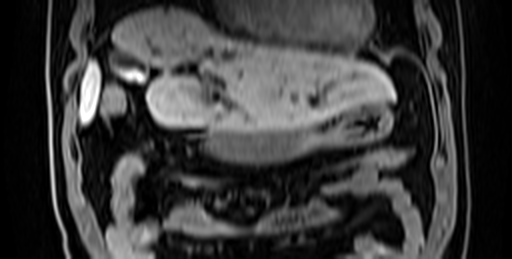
Liver MRI in the hepatobiliary phase after gadoxetic acid, coronal reconstruction from the axial series.
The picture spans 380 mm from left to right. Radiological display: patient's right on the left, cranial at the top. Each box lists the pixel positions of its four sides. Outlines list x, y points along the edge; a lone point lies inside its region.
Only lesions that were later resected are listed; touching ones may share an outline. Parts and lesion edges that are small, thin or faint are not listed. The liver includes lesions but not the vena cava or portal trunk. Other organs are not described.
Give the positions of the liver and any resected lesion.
The liver is seen at left=78, top=57, right=101, bottom=120 and left=112, top=4, right=397, bottom=128.
No lesion that was later resected is cut by this slice.